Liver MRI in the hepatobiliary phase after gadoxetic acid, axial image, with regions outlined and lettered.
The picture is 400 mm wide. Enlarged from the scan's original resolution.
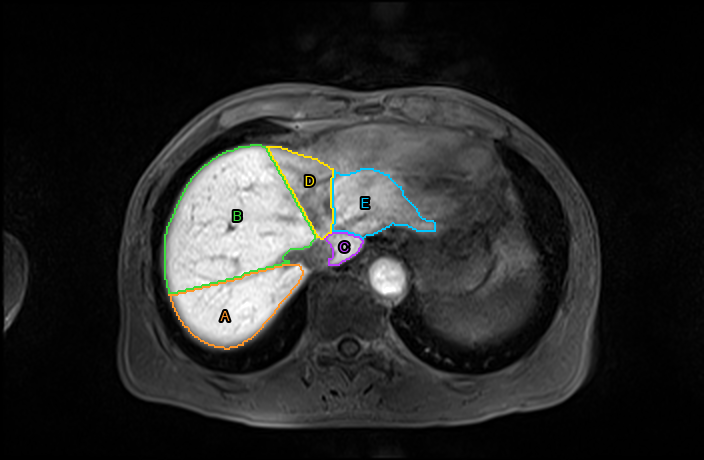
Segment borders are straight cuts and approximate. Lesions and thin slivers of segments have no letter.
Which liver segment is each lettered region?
A: Couinaud segment VII
B: Couinaud segment VIII
C: Couinaud segment I
D: Couinaud segment IV
E: Couinaud segment II